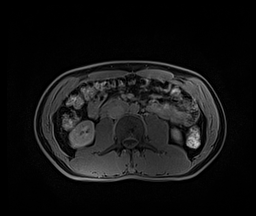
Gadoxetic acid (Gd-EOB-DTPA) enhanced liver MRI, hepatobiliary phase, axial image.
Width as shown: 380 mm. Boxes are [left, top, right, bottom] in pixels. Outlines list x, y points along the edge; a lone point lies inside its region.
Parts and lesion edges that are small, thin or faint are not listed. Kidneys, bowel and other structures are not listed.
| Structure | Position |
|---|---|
| right back muscle group (paraspinal) | outline 111,152 114,152 119,157 122,155 123,152 128,153 129,162 119,175 105,175 103,173 100,177 94,177 79,172 70,166 70,162 74,158 102,157 108,155 |
| left back muscle group (paraspinal) | outline 147,151 151,151 154,154 160,156 183,157 189,159 190,167 185,172 176,174 170,174 168,172 152,174 139,172 136,170 133,163 134,154 137,152 141,156 143,156 |